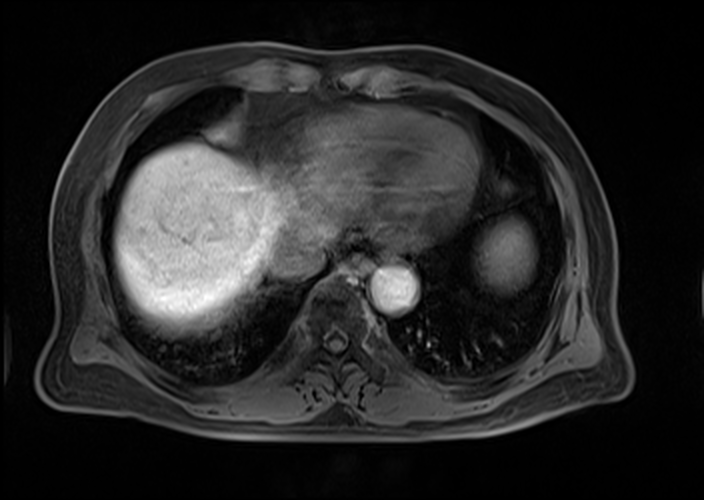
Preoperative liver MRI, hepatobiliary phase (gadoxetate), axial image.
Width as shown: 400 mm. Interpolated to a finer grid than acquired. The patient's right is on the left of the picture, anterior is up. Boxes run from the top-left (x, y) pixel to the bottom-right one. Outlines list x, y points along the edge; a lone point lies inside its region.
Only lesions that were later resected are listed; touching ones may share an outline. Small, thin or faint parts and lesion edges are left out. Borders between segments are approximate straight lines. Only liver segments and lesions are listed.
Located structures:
- Segment IV: (192, 172)
- Segment VII: (184, 314)
- Segment VIII: (166, 252)